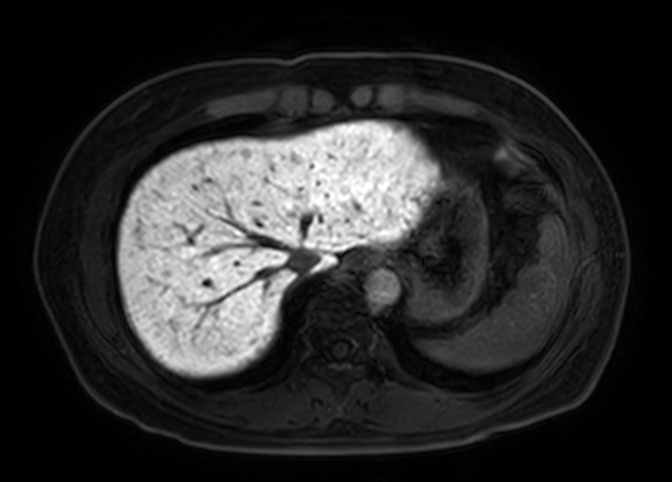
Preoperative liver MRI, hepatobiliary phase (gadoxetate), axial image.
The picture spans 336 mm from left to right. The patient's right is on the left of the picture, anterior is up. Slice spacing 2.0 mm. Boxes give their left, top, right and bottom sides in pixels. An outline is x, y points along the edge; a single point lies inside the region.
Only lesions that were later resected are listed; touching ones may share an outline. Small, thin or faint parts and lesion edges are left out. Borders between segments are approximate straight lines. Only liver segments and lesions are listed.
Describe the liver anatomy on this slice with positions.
Segment 2 lies at left=286, top=120, right=441, bottom=253. Segment 4 lies at outline (238, 138) (285, 140) (303, 243) (282, 245) (140, 185) (152, 168) (178, 152). Segment 7: outline (278, 266) (293, 277) (281, 294) (271, 339) (255, 357) (231, 371) (192, 375) (172, 369) (150, 351) (128, 311) (130, 306). Segment 8: outline (138, 186) (263, 238) (268, 246) (285, 252) (283, 265) (128, 307) (118, 271) (118, 246) (122, 218).
No resected lesion lies on this slice.